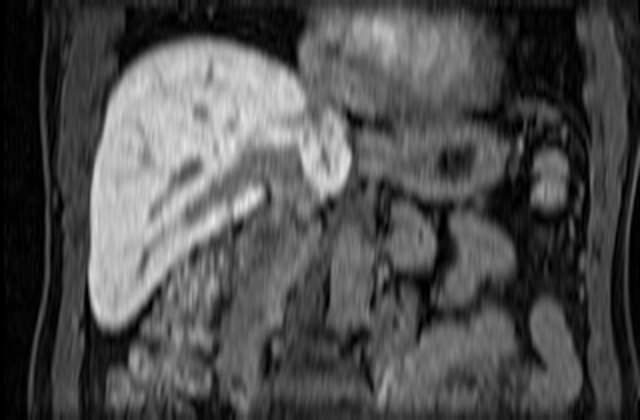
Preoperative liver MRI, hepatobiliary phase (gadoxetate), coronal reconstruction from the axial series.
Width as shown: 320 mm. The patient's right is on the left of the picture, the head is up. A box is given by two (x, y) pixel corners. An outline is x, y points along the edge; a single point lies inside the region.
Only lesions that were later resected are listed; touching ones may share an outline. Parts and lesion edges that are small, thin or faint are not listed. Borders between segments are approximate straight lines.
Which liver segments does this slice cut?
Segments I, IV, V and VIII.
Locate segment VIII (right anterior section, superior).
Outline (169, 42) (238, 42) (251, 56) (272, 63) (293, 92) (283, 99) (285, 110) (293, 113) (287, 120) (287, 145) (94, 146) (114, 85) (137, 56) (150, 56).
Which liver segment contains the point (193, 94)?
Segment VIII (right anterior section, superior).
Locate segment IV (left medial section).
Outline (295, 91) (300, 91) (301, 96) (305, 99) (307, 106) (305, 117) (309, 120) (309, 124) (301, 127) (301, 131) (295, 134) (289, 146) (288, 120) (294, 117) (294, 113) (286, 110) (284, 99) (292, 98).
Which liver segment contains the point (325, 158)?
Segment I (caudate lobe).